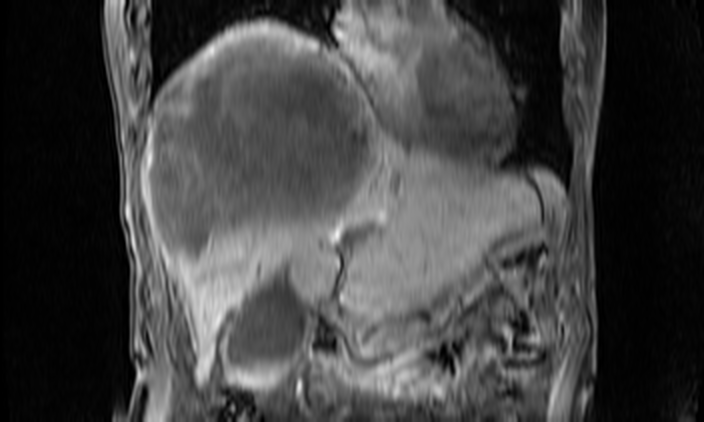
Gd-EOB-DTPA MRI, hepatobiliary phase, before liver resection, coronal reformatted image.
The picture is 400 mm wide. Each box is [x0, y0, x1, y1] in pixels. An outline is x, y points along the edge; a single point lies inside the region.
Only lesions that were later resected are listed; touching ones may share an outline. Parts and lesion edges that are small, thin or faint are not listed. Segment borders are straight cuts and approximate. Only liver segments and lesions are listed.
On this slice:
- Couinaud segment II: outline 393,147 407,153 428,153 455,169 482,169 485,174 526,179 539,201 539,220 530,231 513,231 488,253 366,252 378,233 386,230 388,149
- Couinaud segment III: outline 353,253 486,253 487,257 481,257 466,279 454,289 439,294 436,300 415,305 412,310 399,310 397,315 383,315 380,321 363,321 360,315 346,315 336,299
- Couinaud segment IV: outline 309,53 327,53 347,69 365,91 377,130 393,143 385,230 365,252 352,244 368,243 374,231 325,244 339,267 316,305 306,304 290,278 306,225 306,133 314,109
- Couinaud segment V: outline 179,274 263,275 249,294 243,296 237,309 229,312 229,320 221,323 223,330 219,331 215,338 215,357 206,384 199,384 194,378 196,317 192,315 188,296 178,278
- Couinaud segment VIII: outline 257,16 286,21 329,48 307,54 313,109 305,133 301,251 292,273 286,263 277,263 264,274 177,274 152,241 142,199 140,170 154,101 170,75 217,32
- Focal liver lesion: outline 239,26 286,26 294,47 316,47 333,69 347,69 339,77 363,96 373,162 341,209 308,231 255,231 198,263 167,263 148,204 152,112; located in Couinaud segment VIII, extending into Couinaud segment IV; measuring 150 mm on this slice; darker than the surrounding parenchyma